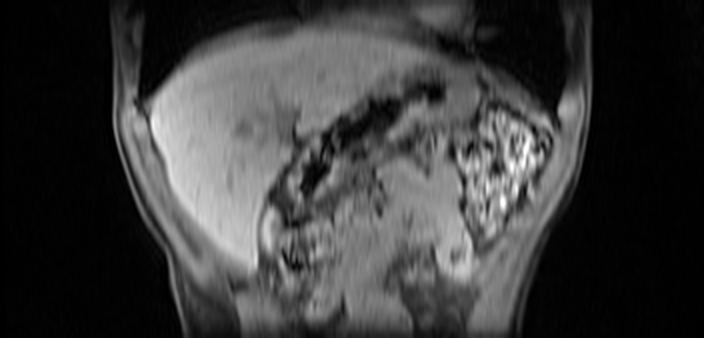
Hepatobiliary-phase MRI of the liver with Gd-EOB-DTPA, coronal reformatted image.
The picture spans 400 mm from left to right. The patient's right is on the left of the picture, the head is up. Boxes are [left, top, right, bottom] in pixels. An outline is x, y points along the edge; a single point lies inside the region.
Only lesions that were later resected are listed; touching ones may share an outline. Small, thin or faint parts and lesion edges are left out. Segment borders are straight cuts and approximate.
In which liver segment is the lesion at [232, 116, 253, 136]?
Segment IV.
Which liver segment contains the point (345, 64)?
Segment II (left lateral section, superior).
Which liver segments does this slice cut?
Segments II, III, IV, V and VIII.
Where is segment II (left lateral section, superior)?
[302, 32, 427, 110].
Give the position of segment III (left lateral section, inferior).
[296, 111, 343, 131].